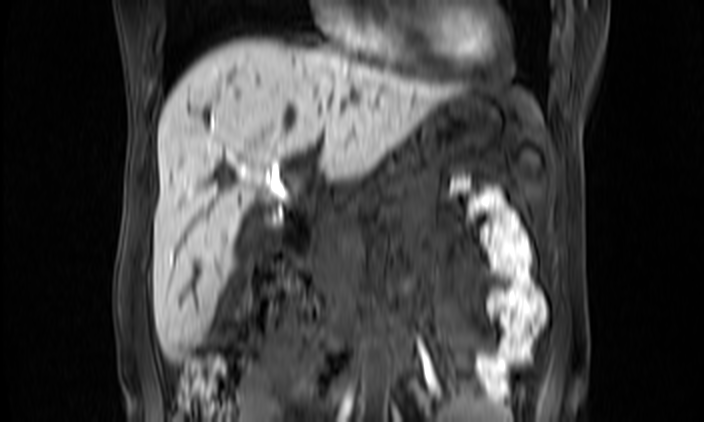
Gd-EOB-DTPA MRI, hepatobiliary phase, before liver resection, coronal reformat.
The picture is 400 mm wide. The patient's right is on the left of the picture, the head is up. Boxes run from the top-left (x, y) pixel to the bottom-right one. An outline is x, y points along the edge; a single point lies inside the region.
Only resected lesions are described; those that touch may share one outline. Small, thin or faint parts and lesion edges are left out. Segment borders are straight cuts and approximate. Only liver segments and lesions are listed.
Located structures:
- Segment II: (377, 108)
- Segment III: (331, 172)
- Segment IV: (316, 84)
- Segment V: (195, 224)
- Segment VIII: (228, 121)